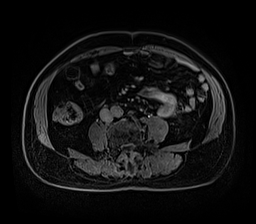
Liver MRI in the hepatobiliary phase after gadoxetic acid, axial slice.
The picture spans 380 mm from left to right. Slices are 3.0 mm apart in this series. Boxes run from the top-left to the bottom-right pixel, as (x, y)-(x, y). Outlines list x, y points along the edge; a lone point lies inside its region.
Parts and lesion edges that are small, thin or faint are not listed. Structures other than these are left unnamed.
Right paraspinal muscle group (erector spinae): outline (104, 158) (109, 161) (114, 161) (118, 165) (116, 169) (122, 171) (123, 174) (118, 176) (110, 173) (106, 176) (107, 177) (103, 176) (102, 174) (90, 174) (74, 163) (75, 160) (94, 160) (99, 162). The left paraspinal muscle group (erector spinae) occupies outline (164, 153) (180, 155) (181, 161) (178, 166) (169, 174) (161, 172) (156, 175) (144, 177) (137, 166) (139, 160) (141, 159) (143, 161) (147, 156) (153, 156) (156, 158) (159, 154) (162, 158).